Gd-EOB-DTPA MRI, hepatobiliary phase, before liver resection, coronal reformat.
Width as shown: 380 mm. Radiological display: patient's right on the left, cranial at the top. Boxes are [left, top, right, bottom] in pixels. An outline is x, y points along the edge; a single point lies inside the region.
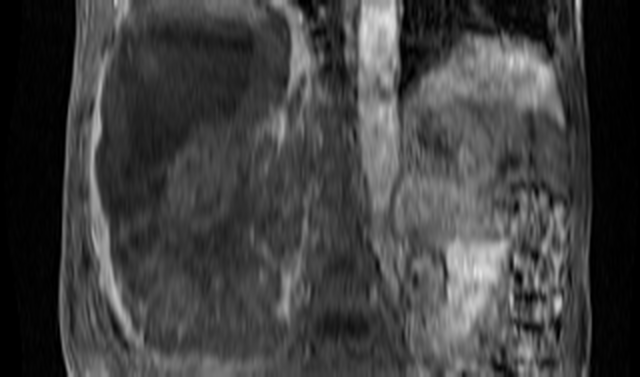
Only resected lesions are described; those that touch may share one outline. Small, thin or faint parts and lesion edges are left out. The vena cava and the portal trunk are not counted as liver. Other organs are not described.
On this slice:
- Liver: box [86, 0, 323, 370] and point (491, 61)
- Spleen: [488, 106, 529, 129]
- Liver lesion: [94, 0, 323, 364]; measuring 237 mm on this slice; darker than the surrounding parenchyma